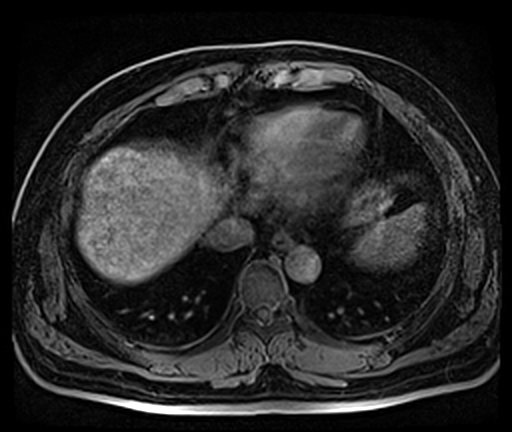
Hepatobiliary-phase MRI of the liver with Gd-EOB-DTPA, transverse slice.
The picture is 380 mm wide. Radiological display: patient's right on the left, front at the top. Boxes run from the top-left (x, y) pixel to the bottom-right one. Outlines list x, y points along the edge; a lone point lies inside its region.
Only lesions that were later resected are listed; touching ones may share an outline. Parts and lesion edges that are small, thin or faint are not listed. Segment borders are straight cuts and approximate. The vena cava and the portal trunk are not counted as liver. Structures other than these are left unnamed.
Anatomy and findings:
- Liver: (78, 148) to (219, 281)
- Spleen: (352, 204) to (421, 269)
This slice passes through no resected lesion.